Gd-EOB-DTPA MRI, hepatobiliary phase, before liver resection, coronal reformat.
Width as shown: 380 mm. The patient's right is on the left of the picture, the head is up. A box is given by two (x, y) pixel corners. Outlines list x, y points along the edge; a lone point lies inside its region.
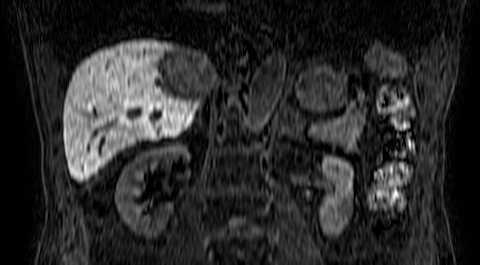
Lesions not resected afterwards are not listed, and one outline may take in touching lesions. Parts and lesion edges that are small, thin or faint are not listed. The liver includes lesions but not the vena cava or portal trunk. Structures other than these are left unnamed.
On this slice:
- Liver: (63, 40)-(217, 181)
- Spleen: (379, 48)-(404, 77)
- Hepatic lesion: (157, 48)-(217, 102); measuring 50 mm on this slice; hypointense to the surrounding liver